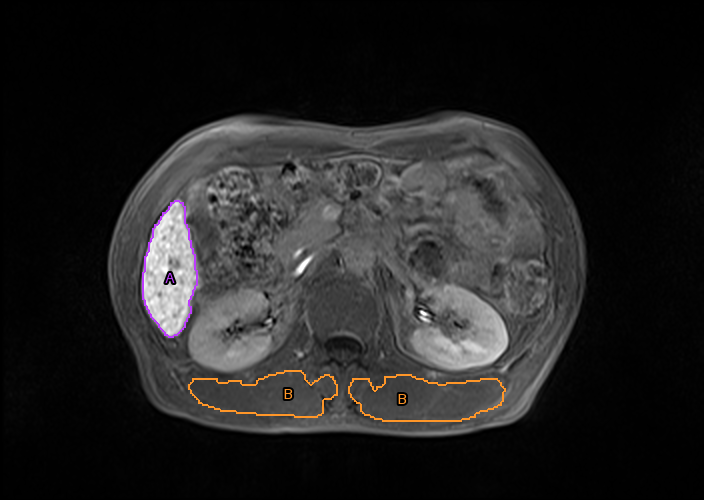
Gd-EOB-DTPA MRI, hepatobiliary phase, before liver resection, transverse slice, with regions outlined and lettered.
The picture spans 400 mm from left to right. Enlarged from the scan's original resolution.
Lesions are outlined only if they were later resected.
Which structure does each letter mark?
A: liver
B: paraspinal muscle group (erector spinae)